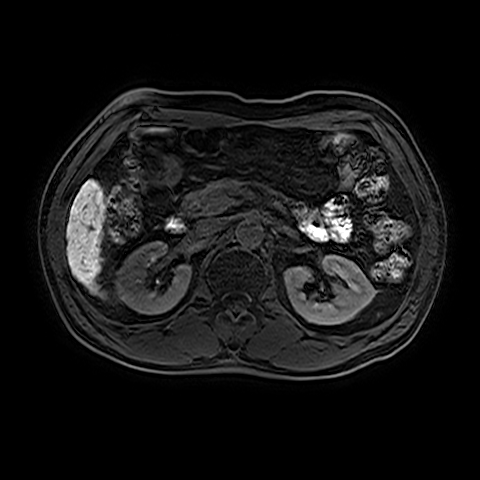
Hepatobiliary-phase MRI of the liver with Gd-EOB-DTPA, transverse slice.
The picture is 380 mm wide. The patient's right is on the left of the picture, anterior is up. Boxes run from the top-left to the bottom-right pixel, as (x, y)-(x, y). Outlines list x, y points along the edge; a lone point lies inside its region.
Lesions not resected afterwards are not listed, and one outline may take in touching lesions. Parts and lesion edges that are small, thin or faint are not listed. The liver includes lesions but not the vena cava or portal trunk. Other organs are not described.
Anatomy and findings:
- Liver: outline (88, 180) (97, 184) (103, 204) (103, 218) (97, 237) (99, 270) (94, 278) (99, 294) (91, 292) (73, 273) (67, 249) (70, 211) (80, 189)
- Right paraspinal muscle group (erector spinae): outline (187, 313) (203, 315) (210, 323) (219, 320) (225, 320) (228, 323) (231, 336) (226, 341) (222, 336) (219, 338) (222, 347) (218, 353) (176, 360) (149, 357) (130, 348) (131, 338) (149, 332) (163, 333)
- Left paraspinal muscle group (erector spinae): outline (275, 317) (285, 317) (291, 321) (300, 333) (300, 340) (320, 340) (336, 345) (340, 351) (339, 357) (319, 366) (293, 368) (250, 354) (246, 346) (251, 339) (243, 341) (240, 328) (248, 322) (261, 325) (264, 319)